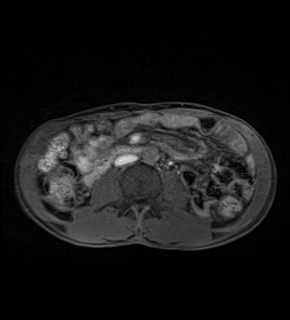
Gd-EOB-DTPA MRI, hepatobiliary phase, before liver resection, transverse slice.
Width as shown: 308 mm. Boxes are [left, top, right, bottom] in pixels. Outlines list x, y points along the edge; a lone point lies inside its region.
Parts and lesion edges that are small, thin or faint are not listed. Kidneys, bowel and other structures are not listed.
{"right paraspinal muscle group": "outline 108,213 114,213 117,218 125,217 127,215 131,216 133,221 130,229 131,234 125,238 118,239 109,239 106,237 86,238 74,235 69,231 71,223 91,215", "left paraspinal muscle group": "(171, 229)"}